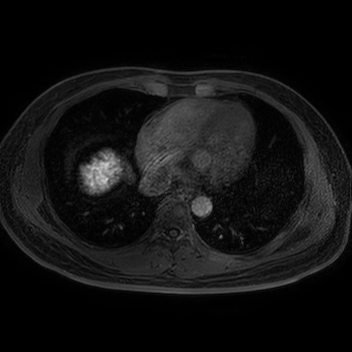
Preoperative liver MRI, hepatobiliary phase (gadoxetate), axial image.
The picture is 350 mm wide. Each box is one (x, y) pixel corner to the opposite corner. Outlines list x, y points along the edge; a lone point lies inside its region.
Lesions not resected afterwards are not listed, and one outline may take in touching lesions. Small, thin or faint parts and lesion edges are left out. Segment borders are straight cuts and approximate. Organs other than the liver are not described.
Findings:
- Segment IV: outline 104,150 110,150 116,154 120,163 120,172 118,176 115,176 113,173 90,164 85,164 89,163 99,152
- Segment VIII: outline 84,164 113,174 115,177 117,177 106,190 100,192 91,192 86,188 82,176 81,167